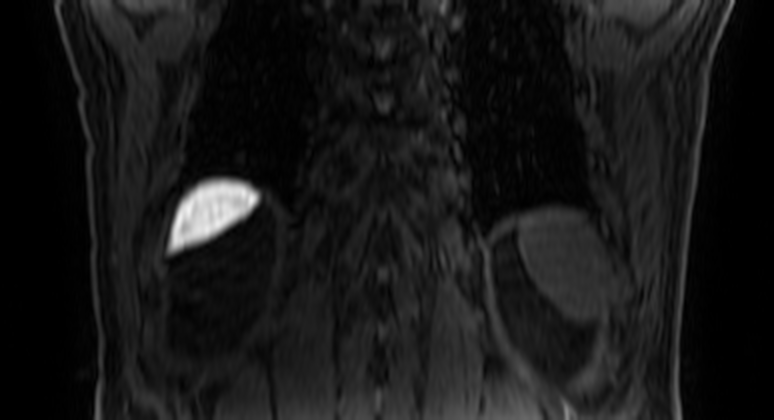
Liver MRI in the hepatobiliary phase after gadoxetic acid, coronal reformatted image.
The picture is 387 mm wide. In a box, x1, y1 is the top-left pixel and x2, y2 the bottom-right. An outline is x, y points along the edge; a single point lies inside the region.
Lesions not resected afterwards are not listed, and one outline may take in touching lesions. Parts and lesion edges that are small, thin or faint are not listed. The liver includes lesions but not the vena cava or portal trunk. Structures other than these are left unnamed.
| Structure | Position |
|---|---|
| liver | outline 211,180 240,180 246,184 251,189 247,210 208,239 171,251 170,237 180,209 |
| spleen | outline 529,216 570,216 593,237 601,298 599,306 583,317 588,323 565,315 570,309 561,307 530,274 522,250 524,221 |